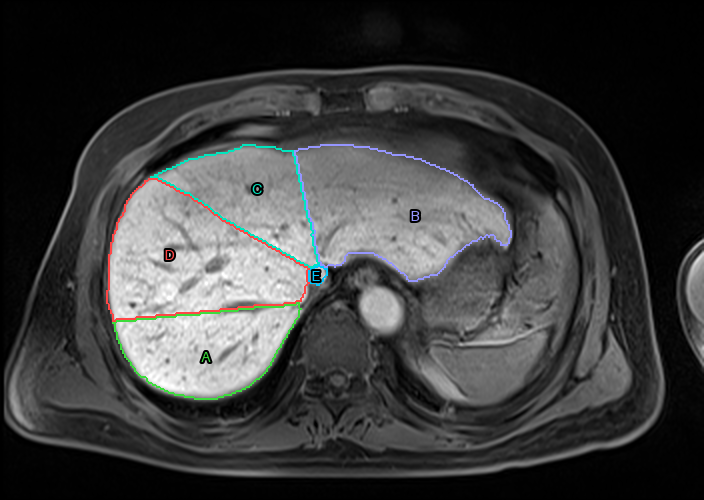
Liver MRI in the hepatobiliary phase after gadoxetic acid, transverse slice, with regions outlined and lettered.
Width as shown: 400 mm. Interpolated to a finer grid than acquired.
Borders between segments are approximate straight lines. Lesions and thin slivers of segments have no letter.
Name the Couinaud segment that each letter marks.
A: segment VII
B: segment II
C: segment IV
D: segment VIII
E: segment I